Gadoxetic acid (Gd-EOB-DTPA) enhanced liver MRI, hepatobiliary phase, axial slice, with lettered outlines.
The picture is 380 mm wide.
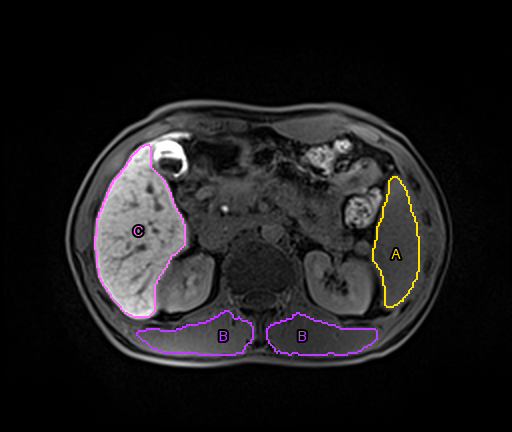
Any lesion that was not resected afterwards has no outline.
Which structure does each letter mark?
A: spleen
B: back muscle group (paraspinal)
C: liver